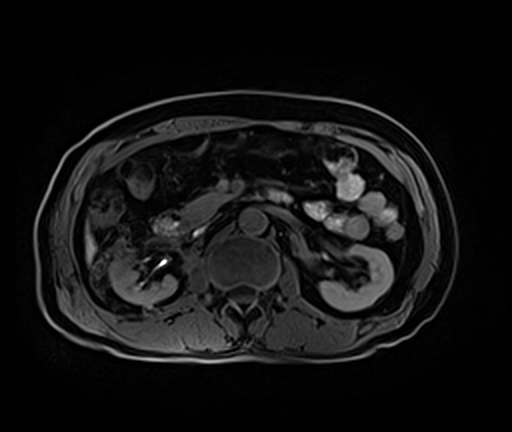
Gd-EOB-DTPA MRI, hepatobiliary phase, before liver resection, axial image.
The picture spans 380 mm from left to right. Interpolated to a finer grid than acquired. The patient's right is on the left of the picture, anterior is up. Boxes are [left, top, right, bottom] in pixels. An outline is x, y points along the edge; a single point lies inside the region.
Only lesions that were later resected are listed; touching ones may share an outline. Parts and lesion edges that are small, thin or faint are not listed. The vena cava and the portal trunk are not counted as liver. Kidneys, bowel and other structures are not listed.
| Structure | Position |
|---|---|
| right paraspinal muscle group (erector spinae) | outline 210,294 211,301 207,309 220,318 231,318 239,326 237,339 227,347 150,349 134,345 116,331 116,326 120,322 167,322 175,320 178,316 191,314 |
| left paraspinal muscle group (erector spinae) | [248, 308, 355, 351] |